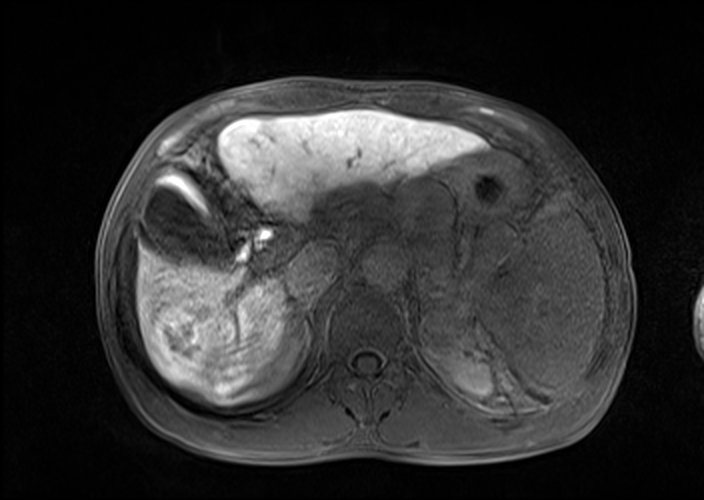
Gadoxetic acid (Gd-EOB-DTPA) enhanced liver MRI, hepatobiliary phase, transverse slice.
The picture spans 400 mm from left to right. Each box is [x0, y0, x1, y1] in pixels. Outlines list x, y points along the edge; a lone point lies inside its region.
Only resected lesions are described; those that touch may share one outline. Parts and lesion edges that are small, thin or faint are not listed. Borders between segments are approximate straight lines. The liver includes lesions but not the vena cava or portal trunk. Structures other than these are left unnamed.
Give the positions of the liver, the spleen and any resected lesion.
The liver is seen at [136, 244, 293, 405] and [216, 108, 489, 221]. The spleen lies at [490, 210, 601, 395]. Focal liver lesion: [140, 292, 207, 377], in segment 6, partly also segment 5, 54 mm across on this slice.